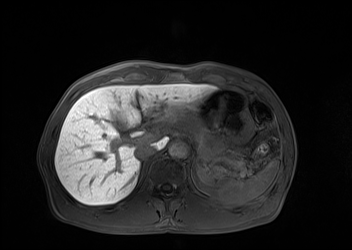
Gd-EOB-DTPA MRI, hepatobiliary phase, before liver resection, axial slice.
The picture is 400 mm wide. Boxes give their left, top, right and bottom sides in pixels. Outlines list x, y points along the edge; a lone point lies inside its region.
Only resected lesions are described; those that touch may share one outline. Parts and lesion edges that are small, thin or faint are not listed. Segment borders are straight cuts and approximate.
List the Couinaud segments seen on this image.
Segments 1, 3, 4, 5 and 6.
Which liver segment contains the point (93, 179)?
Segment 6.
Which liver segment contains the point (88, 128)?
Segment 5.
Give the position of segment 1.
left=154, top=137, right=168, bottom=149.
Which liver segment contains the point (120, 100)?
Segment 4.